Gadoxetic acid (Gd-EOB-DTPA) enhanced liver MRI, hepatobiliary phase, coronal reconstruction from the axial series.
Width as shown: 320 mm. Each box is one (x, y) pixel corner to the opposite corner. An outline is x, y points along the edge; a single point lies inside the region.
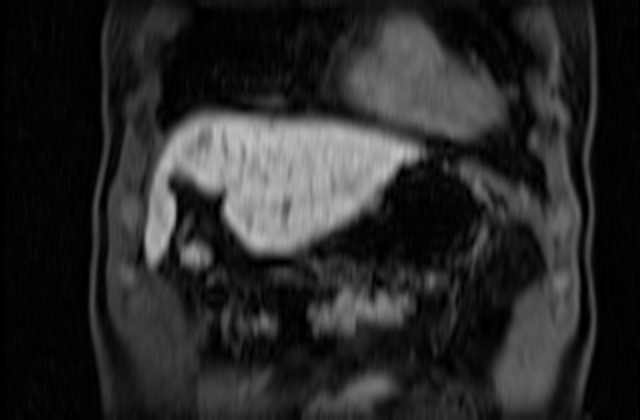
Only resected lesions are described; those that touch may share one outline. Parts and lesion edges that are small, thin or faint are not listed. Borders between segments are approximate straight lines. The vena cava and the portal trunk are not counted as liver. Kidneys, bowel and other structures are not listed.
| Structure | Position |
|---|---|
| liver | outline 189,112 356,119 359,126 404,133 423,152 420,160 403,162 393,180 383,183 382,195 359,204 356,223 296,251 249,251 222,222 224,197 197,195 198,183 186,180 186,169 171,167 177,222 169,250 149,265 148,183 174,127 |
No lesion that was later resected is cut by this slice.